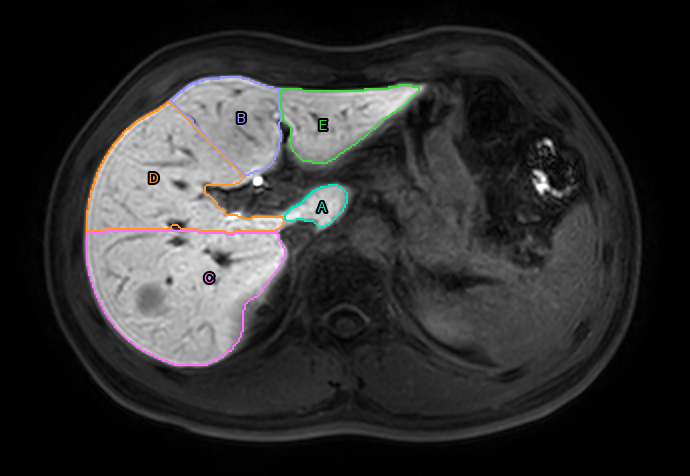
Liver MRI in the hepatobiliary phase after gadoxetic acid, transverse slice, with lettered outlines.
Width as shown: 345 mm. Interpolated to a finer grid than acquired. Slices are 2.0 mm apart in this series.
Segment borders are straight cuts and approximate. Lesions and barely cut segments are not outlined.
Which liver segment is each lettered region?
A: S1
B: S4
C: S6
D: S5
E: S3